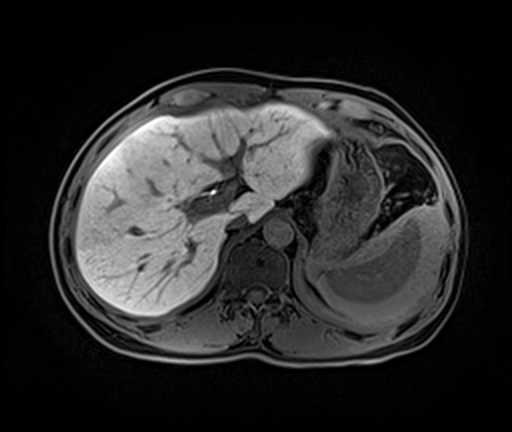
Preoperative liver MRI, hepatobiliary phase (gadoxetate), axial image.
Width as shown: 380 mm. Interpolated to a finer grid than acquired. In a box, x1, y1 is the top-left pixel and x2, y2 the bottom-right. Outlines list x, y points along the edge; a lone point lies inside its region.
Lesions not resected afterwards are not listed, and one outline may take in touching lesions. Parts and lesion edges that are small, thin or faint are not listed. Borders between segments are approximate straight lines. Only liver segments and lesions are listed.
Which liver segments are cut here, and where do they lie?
S1 is seen at outline 242,192 259,192 271,198 273,209 264,211 255,221 248,221 247,213 244,213 241,217 236,217 233,221 226,219 224,210 240,196 243,196. S3 occupies outline 266,104 297,104 329,128 329,137 311,146 307,179 275,203 248,187 242,171 248,138 237,144 235,155 222,161 218,127 222,110 249,110. S4 occupies outline 210,114 217,114 221,161 209,160 217,172 217,179 201,187 192,185 128,137 138,126 162,116 189,118. S5 is seen at outline 126,136 199,190 195,195 183,198 186,228 214,214 223,214 225,229 183,233 78,233 76,224 86,182 98,167 100,160. S6: outline 150,232 221,232 223,243 219,248 215,271 209,283 199,293 185,303 168,309 163,315 132,315 110,305 90,287 76,267 74,240 76,234.
This slice passes through no resected lesion.